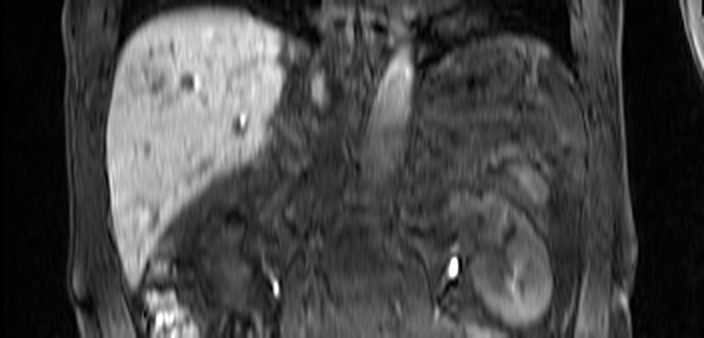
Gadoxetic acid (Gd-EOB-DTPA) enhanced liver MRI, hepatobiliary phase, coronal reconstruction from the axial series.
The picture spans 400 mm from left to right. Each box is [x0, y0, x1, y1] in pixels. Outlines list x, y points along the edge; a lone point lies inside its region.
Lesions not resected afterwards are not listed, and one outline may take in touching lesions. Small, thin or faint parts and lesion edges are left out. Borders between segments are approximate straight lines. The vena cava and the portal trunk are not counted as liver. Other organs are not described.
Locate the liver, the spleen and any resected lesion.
The liver is seen at outline 181,5 230,5 233,11 247,11 255,21 272,26 279,40 290,42 295,51 273,107 277,114 269,141 246,163 237,163 208,179 173,212 147,254 137,283 131,284 118,246 110,199 106,133 112,91 124,48 134,33 162,11 178,11. Spleen: outline 554,85 561,85 561,88 567,91 569,98 575,101 577,114 581,117 583,162 580,168 568,167 568,143 560,130 558,96 554,93.
No resected lesion lies on this slice.